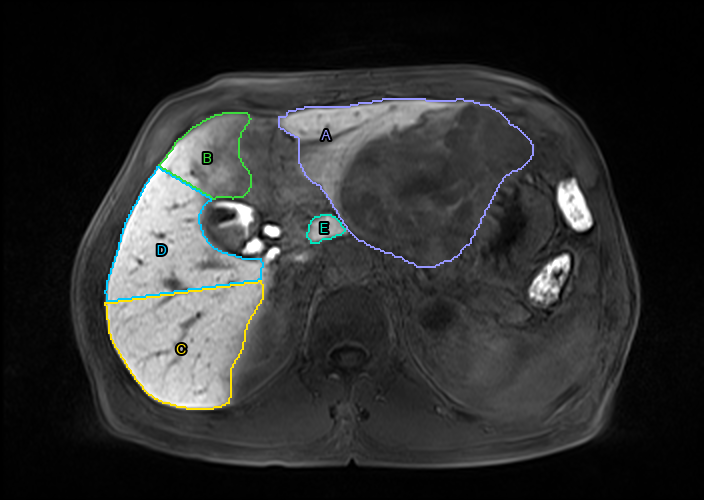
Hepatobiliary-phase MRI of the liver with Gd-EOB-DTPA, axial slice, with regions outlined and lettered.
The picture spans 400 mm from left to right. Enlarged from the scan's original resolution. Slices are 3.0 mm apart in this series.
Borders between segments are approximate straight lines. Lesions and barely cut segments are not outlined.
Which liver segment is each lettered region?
A: Couinaud segment III
B: Couinaud segment IV
C: Couinaud segment VI
D: Couinaud segment V
E: Couinaud segment I